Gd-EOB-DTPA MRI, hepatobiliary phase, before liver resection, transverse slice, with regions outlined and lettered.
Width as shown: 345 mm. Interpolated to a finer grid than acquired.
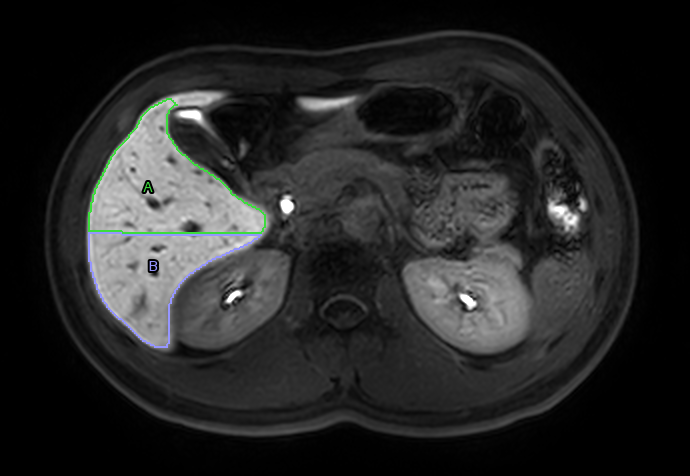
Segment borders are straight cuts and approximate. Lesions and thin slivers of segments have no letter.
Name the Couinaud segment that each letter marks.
A: segment V
B: segment VI